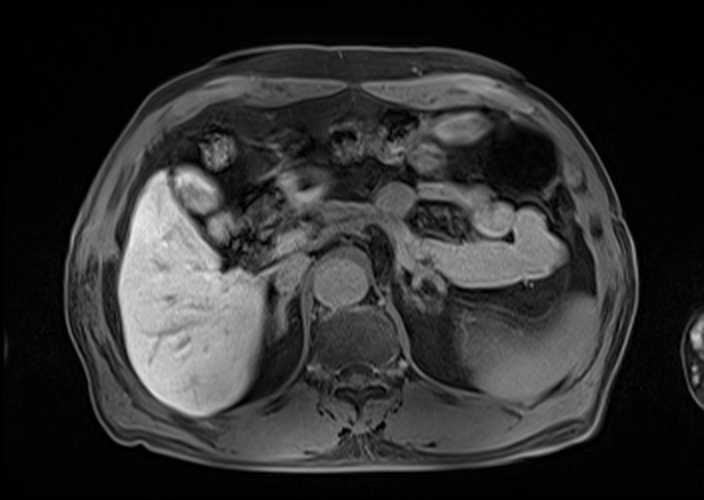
Preoperative liver MRI, hepatobiliary phase (gadoxetate), axial slice.
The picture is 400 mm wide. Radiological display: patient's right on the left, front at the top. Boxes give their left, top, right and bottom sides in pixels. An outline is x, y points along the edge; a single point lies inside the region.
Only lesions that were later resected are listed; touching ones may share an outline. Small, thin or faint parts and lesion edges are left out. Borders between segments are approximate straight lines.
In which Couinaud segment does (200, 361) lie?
Segment VI.
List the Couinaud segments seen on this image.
Segments V and VI.
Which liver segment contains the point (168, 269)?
Segment V.